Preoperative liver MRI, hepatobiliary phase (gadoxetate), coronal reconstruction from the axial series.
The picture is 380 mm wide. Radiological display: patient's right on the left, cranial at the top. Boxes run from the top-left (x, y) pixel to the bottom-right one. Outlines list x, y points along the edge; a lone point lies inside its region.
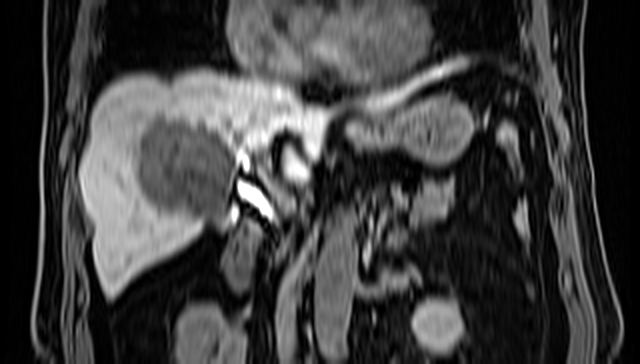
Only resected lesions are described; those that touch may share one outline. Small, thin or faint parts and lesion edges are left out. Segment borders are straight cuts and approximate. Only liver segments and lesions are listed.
Segment 1: outline 284,142 295,142 295,150 299,152 300,156 305,158 307,165 311,168 309,173 311,180 308,186 299,186 296,181 284,180 280,165 284,160 282,155. Segment 2 lies at outline 290,91 299,97 303,106 326,106 329,111 341,112 331,117 331,125 323,127 323,135 333,137 332,141 300,141 300,137 294,135 292,107 288,99 and outline 443,61 465,64 460,70 449,70 446,80 419,85 402,105 393,105 390,110 355,105 348,99 364,96 367,91 394,91 411,76 422,76. Segment 3 lies at (300, 142) to (325, 161). Segment 4 is seen at outline 250,81 274,81 283,91 289,91 287,99 291,107 293,135 281,135 278,141 271,142 268,151 254,151 248,130 246,117. Segment 5 occupies (80, 167) to (237, 297). Segment 8 occupies (80, 71) to (253, 166). The liver lesion is seen at (136, 116) to (237, 216), located in segments 5 and 8, longest diameter 69 mm here, hypointense relative to the liver.